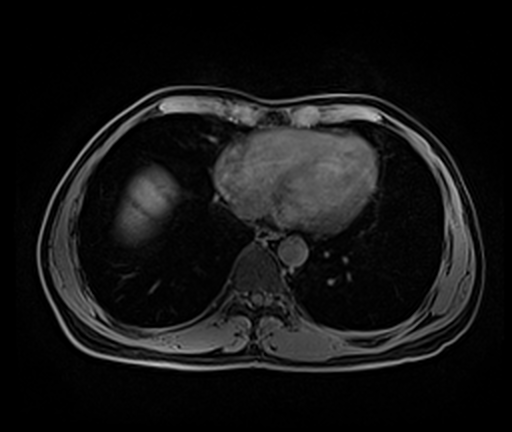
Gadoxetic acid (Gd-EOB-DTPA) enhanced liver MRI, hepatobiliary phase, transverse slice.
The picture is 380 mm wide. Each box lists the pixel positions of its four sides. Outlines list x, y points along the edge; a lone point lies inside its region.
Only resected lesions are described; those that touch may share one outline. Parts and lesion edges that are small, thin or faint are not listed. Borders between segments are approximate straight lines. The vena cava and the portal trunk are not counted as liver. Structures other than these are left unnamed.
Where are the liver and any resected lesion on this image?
Liver: left=114, top=168, right=179, bottom=245.
No resected lesion lies on this slice.